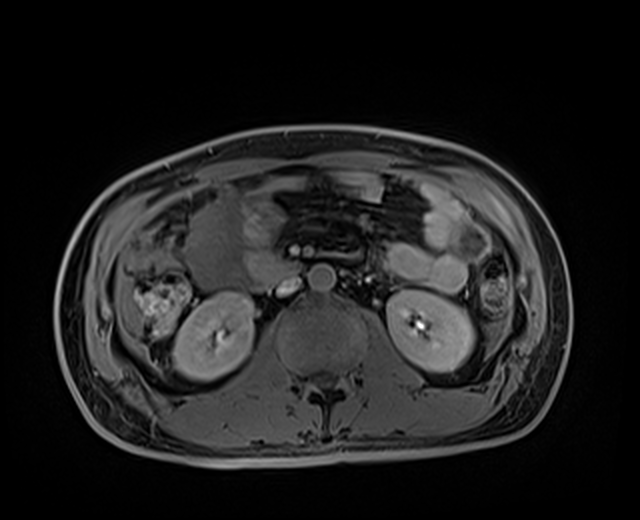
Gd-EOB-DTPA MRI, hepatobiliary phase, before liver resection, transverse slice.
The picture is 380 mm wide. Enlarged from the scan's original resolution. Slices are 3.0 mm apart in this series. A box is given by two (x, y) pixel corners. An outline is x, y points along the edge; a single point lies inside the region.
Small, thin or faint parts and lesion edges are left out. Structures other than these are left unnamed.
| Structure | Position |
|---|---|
| right paraspinal muscle group (erector spinae) | outline (286, 392) (317, 412) (319, 437) (310, 437) (312, 430) (308, 429) (297, 432) (303, 443) (250, 439) (239, 447) (216, 447) (170, 429) (170, 416) (188, 402) (261, 400) |
| left paraspinal muscle group (erector spinae) | outline (370, 392) (403, 392) (424, 398) (483, 394) (491, 400) (491, 409) (475, 425) (445, 435) (408, 437) (405, 431) (392, 429) (385, 435) (348, 437) (350, 430) (347, 427) (334, 429) (334, 410) |